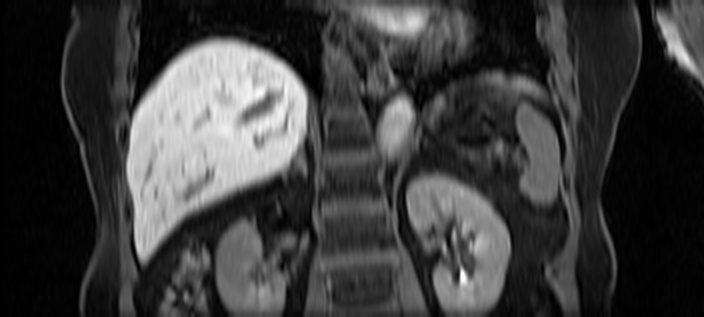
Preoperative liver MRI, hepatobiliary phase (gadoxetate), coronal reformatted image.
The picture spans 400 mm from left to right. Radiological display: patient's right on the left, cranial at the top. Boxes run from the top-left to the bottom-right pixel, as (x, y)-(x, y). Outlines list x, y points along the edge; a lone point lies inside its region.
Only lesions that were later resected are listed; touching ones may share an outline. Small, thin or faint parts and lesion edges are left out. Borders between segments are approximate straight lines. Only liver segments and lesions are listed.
S5 is seen at outline (132, 127) (253, 127) (253, 183) (241, 184) (229, 194) (221, 194) (218, 200) (209, 200) (196, 210) (187, 210) (173, 223) (149, 257) (141, 258) (134, 236) (134, 196) (126, 172). S6 is seen at outline (254, 127) (303, 127) (289, 162) (276, 173) (269, 173) (266, 179) (254, 179). S7: outline (254, 48) (278, 58) (303, 85) (304, 126) (254, 126). S8 lies at outline (201, 42) (246, 42) (253, 48) (253, 126) (132, 126) (140, 101) (152, 85) (158, 83) (168, 64) (181, 53) (188, 53) (190, 48) (198, 48).
No resected lesion lies on this slice.